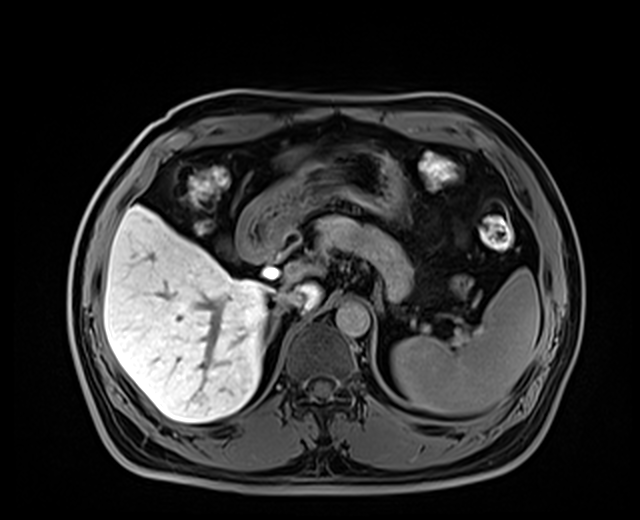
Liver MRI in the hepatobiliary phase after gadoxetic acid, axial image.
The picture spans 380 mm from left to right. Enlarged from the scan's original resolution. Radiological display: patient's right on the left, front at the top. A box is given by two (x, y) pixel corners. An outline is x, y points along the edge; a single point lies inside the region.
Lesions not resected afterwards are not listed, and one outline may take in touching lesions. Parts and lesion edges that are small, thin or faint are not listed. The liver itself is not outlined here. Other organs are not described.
Findings:
- Spleen: outline (520, 270) (529, 272) (535, 286) (537, 331) (515, 379) (493, 401) (475, 409) (432, 407) (404, 391) (394, 375) (394, 350) (410, 340) (437, 342) (448, 352) (463, 350) (474, 336) (482, 333) (488, 310) (502, 288)